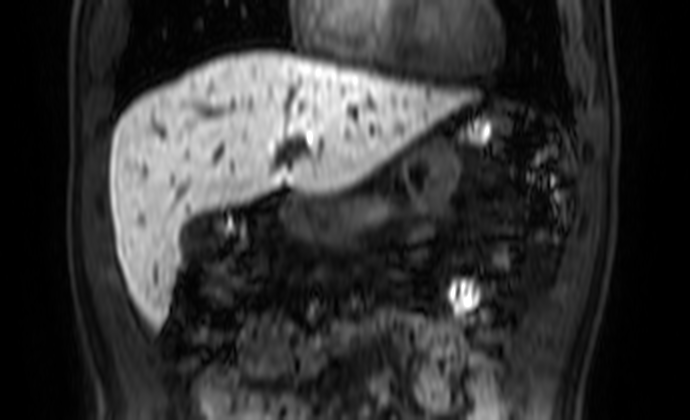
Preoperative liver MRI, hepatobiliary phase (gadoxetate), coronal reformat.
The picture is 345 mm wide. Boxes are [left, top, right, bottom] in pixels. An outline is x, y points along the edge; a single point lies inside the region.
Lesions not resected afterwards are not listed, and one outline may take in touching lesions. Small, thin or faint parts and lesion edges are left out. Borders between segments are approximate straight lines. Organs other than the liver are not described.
{"segment II": "(354, 105)", "segment III": "(332, 164)", "segment IV": "(272, 97)", "segment V": "(149, 205)", "segment VIII": "(179, 126)"}
No resected lesion lies on this slice.